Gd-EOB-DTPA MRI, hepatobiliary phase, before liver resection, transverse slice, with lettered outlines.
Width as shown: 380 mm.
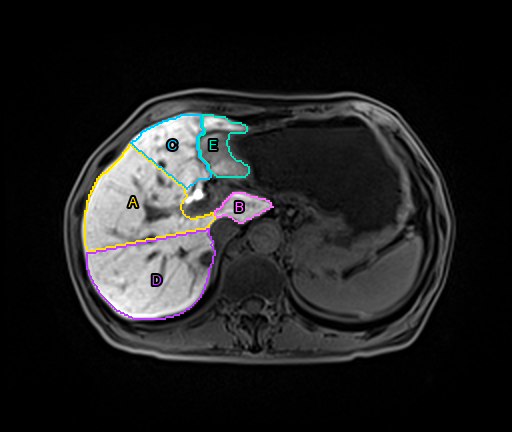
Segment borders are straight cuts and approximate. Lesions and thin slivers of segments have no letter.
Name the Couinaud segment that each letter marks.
A: segment VIII
B: segment I
C: segment IV
D: segment VII
E: segment III